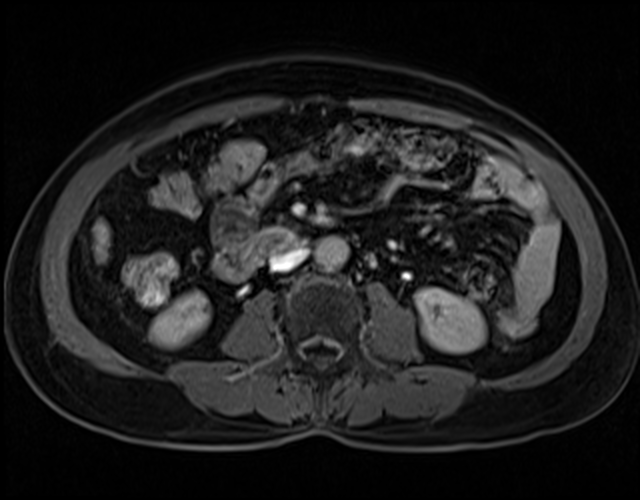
Gadoxetic acid (Gd-EOB-DTPA) enhanced liver MRI, hepatobiliary phase, axial slice.
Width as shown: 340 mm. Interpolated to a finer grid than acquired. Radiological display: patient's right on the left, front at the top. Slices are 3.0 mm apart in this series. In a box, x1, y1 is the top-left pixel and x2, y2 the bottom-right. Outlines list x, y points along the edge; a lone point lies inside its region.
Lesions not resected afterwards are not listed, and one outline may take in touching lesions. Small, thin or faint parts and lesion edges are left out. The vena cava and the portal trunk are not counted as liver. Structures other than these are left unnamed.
{"right paraspinal musculature": "x1=186 y1=378 x2=311 y2=421", "left paraspinal musculature": "x1=328 y1=372 x2=463 y2=425"}
No resected lesion lies on this slice.